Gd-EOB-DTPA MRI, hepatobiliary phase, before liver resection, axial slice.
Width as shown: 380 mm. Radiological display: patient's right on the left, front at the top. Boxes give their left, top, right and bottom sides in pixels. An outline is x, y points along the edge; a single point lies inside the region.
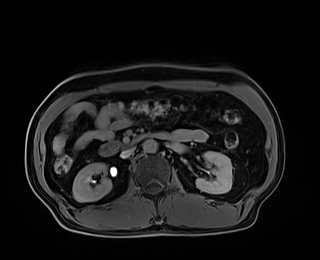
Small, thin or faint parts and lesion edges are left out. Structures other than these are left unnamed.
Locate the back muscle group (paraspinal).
The right back muscle group (paraspinal) occupies outline (140, 200) (148, 200) (153, 206) (152, 217) (145, 227) (134, 226) (131, 228) (110, 228) (93, 226) (84, 222) (79, 217) (79, 212) (82, 210) (109, 211) (121, 206) (135, 203). Left back muscle group (paraspinal): outline (172, 194) (182, 199) (196, 197) (213, 207) (232, 206) (237, 211) (238, 216) (231, 223) (218, 226) (178, 225) (174, 227) (168, 225) (159, 217) (158, 205).